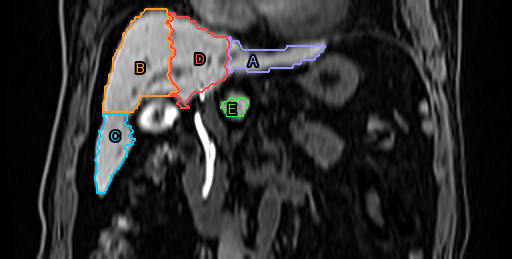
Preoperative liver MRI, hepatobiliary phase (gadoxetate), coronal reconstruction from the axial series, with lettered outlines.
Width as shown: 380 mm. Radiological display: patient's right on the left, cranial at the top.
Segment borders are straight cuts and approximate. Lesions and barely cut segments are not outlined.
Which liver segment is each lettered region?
A: segment II
B: segment VIII
C: segment V
D: segment IV
E: segment I